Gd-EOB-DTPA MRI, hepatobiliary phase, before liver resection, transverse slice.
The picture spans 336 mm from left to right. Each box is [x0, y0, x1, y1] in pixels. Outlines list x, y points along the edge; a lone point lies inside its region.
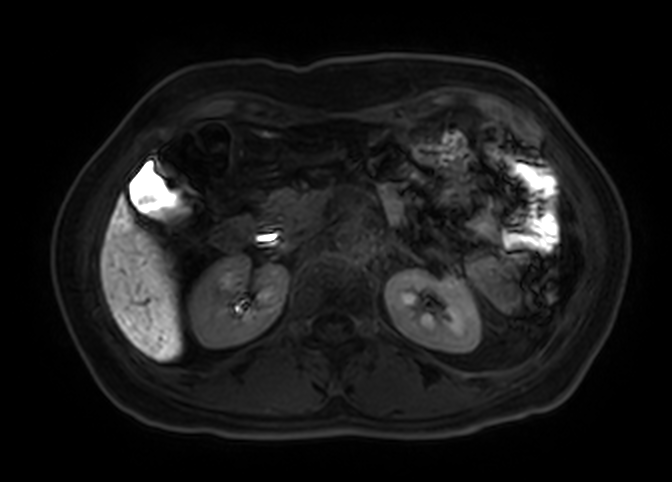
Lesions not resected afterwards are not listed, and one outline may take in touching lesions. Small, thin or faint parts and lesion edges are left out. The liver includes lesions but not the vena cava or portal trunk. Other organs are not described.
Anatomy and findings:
- Liver: outline 120,194 127,198 129,213 137,225 157,240 165,258 165,279 173,296 179,336 177,353 167,359 146,353 126,335 112,313 104,289 102,248